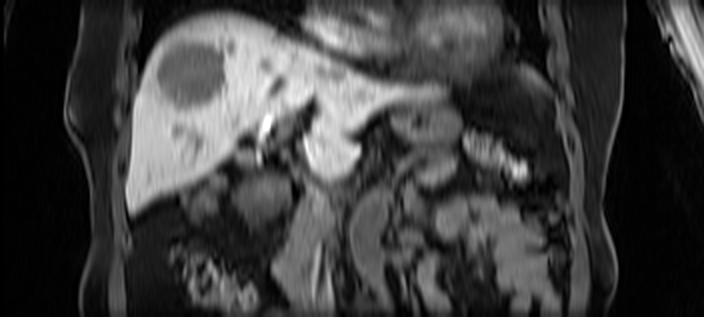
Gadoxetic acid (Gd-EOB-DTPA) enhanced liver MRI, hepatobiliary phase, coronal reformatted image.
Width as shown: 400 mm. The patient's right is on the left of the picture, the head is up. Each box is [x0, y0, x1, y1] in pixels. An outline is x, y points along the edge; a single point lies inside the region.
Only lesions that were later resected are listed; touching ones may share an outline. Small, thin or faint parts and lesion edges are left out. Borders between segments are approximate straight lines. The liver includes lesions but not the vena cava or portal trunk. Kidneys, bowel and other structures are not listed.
The liver is seen at outline 204,11 239,11 262,21 285,42 298,42 381,85 441,85 441,99 391,99 371,110 351,133 357,157 338,179 321,179 310,167 304,138 314,107 299,105 249,126 200,179 129,210 132,112 146,64 173,26. The hepatic lesion occupies outline 173,37 208,37 225,54 225,88 219,91 212,105 171,105 156,88 158,59 164,51 162,43 170,42, in segment 8, longest diameter 45 mm here, hypointense to the surrounding liver.